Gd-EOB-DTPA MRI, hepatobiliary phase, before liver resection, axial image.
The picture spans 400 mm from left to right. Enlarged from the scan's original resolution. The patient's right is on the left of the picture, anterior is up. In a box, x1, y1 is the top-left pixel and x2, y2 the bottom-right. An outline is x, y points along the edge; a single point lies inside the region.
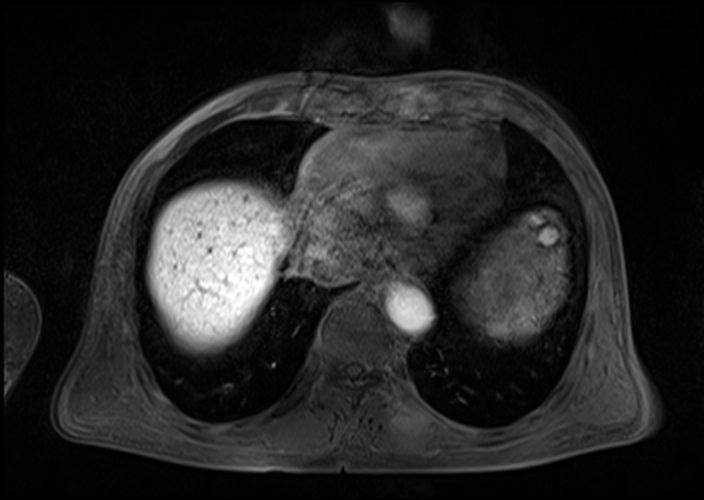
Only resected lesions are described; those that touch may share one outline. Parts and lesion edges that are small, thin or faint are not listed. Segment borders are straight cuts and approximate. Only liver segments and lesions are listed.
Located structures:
- Segment IV: outline 208,186 235,186 253,194 258,200 261,200 274,212 277,212 278,216 281,216 283,231
- Segment VII: outline 266,272 271,272 275,281 259,311 231,341 213,349 198,351 176,341 154,305 152,296 160,292
- Segment VIII: outline 200,184 279,228 285,236 283,249 271,271 265,273 150,293 148,260 154,224 176,194